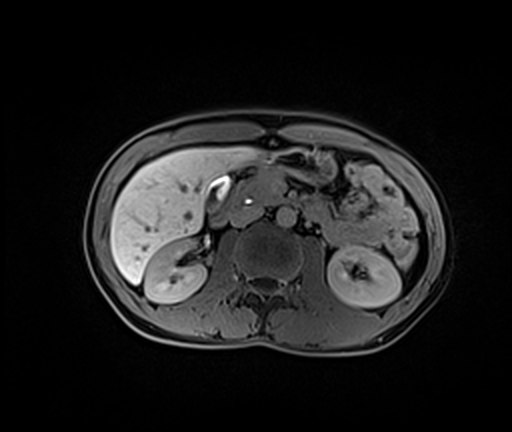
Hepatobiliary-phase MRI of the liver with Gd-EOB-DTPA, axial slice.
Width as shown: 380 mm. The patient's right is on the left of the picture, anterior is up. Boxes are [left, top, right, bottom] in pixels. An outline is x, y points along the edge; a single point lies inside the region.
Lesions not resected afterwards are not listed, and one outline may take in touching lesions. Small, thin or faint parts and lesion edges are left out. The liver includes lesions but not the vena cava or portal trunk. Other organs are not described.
The liver occupies outline 214,148 251,148 255,153 239,165 216,173 209,180 199,229 176,237 154,251 143,268 139,283 132,283 120,271 112,253 112,220 122,190 140,168 168,154 182,150. The right paraspinal muscle group occupies outline 214,292 221,292 225,296 223,305 232,312 247,310 259,318 253,335 234,341 226,339 223,333 192,333 164,321 164,308 201,308. The left paraspinal muscle group is seen at [272, 302, 377, 345].